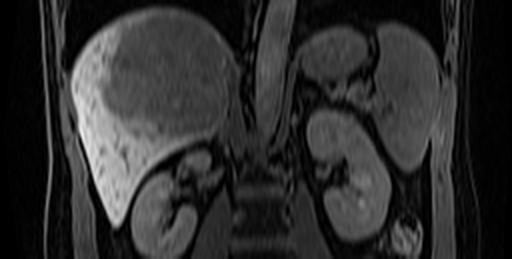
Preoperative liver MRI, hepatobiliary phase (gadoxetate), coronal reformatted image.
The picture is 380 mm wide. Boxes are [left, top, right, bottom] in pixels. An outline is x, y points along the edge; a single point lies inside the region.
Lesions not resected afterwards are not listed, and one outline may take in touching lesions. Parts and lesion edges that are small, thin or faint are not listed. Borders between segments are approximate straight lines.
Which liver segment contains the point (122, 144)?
Segment VI.
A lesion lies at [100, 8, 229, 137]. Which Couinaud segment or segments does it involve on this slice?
Segment VII, partly also segment VI.
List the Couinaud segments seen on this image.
Segments VI and VII.
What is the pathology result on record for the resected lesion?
Hepatocellular carcinoma.